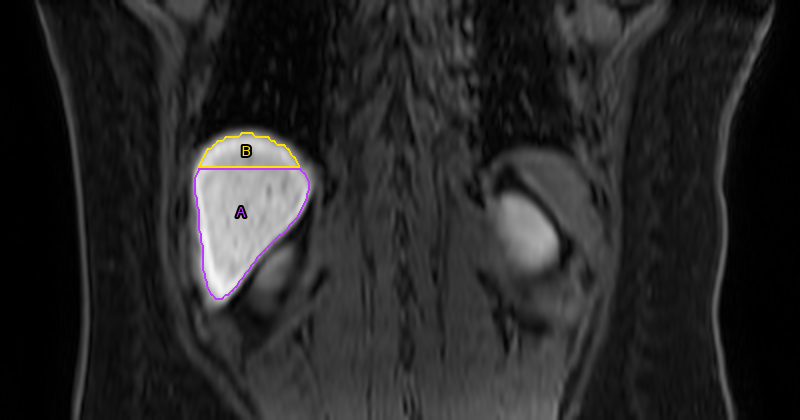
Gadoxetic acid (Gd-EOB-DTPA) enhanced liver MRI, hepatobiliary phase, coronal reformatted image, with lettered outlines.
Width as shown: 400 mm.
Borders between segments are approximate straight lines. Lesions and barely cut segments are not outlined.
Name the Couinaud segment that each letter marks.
A: segment VI (right posterior section, inferior)
B: segment VII (right posterior section, superior)